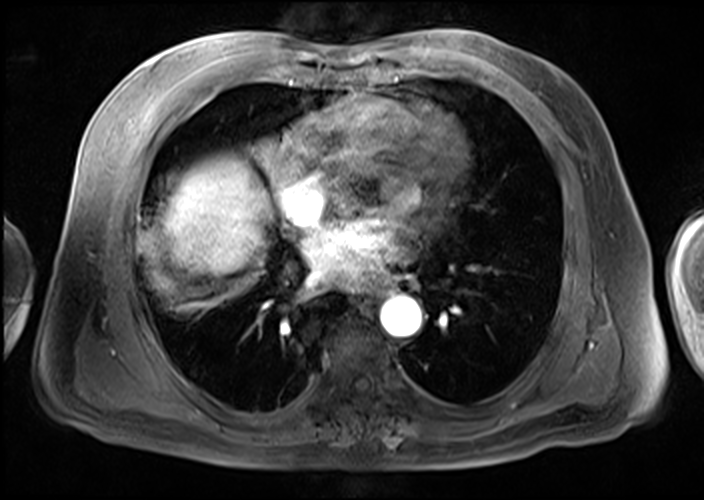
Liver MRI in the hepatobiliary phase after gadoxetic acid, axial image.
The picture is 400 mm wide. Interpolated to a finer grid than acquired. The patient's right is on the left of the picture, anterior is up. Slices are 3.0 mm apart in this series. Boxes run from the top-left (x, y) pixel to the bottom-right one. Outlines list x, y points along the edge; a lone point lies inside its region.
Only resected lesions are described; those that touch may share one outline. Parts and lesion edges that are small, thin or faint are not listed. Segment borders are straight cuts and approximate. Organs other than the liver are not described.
Segment VIII occupies outline 212,152 229,152 245,158 257,170 271,204 269,225 257,253 241,269 225,275 202,275 178,267 166,255 160,239 160,218 172,182 190,162.
This slice passes through no resected lesion.